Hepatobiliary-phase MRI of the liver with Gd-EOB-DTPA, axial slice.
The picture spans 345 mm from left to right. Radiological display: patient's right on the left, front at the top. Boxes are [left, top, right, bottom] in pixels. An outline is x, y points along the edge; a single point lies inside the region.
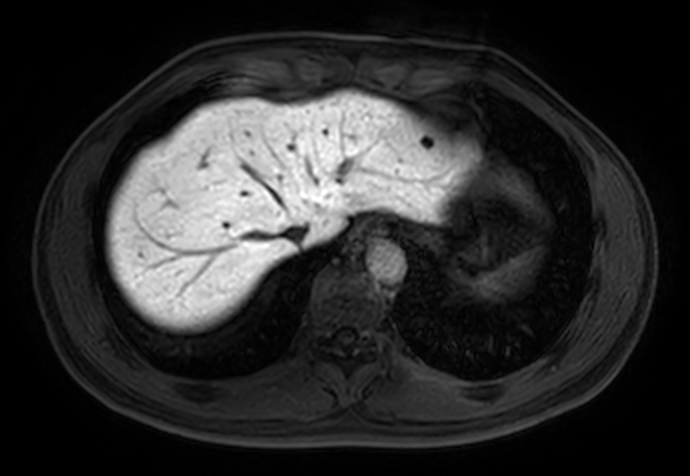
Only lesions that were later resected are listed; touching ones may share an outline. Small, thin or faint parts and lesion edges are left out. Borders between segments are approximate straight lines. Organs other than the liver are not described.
Segment I (caudate lobe): outline 316,208 333,210 334,212 343,214 345,216 345,225 329,239 324,239 317,243 306,243 308,228 300,221 300,218 304,212 315,210. Segment II (left lateral section, superior) occupies outline 340,92 385,100 477,146 477,165 447,198 437,219 416,219 387,207 360,209 347,215 320,207 322,100. Segment IV (left medial section): outline 244,98 282,106 321,102 319,207 304,211 301,217 296,215 269,185 190,119 204,106. Segment VII (right posterior section, superior) lies at outline 240,236 275,236 287,240 293,249 268,265 227,313 205,325 174,327 152,319 132,301 114,271 112,246. Segment VIII (right anterior section, superior) lies at outline 188,120 227,148 278,202 299,216 299,221 277,233 110,245 112,206 132,164 144,150 169,138.
No resected lesion lies on this slice.